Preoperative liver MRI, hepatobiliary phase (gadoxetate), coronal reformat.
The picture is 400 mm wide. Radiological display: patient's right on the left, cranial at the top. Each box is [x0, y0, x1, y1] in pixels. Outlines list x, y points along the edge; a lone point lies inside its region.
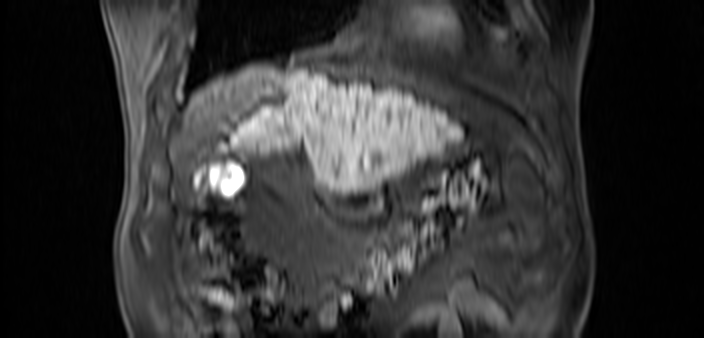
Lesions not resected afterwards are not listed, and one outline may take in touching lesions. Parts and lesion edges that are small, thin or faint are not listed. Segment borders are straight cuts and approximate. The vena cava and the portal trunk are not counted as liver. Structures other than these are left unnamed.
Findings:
- Liver: [218, 74, 465, 194]
- Spleen: [504, 158, 543, 216]
This slice passes through no resected lesion.